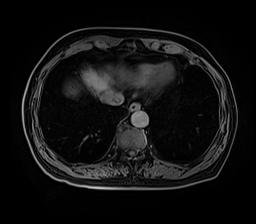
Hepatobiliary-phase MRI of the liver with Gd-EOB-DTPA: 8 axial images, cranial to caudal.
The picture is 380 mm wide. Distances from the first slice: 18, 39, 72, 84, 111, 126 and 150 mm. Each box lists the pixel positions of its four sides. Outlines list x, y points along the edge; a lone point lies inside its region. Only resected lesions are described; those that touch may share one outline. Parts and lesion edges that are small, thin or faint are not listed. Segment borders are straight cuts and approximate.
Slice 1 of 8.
Seen here: segments 4 and 8.
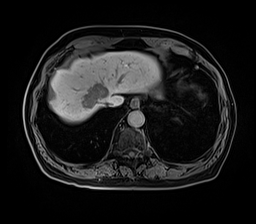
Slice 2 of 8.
Seen here: segments 1, 2, 4, 7 and 8. Hepatic lesion at left=82, top=84, right=109, bottom=108, in segment 8, extending into segment 4, longest diameter 46 mm here, darker than the surrounding parenchyma.
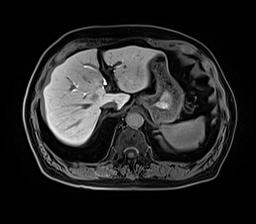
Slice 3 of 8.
Seen here: segments 1, 3, 4, 7 and 8. Hepatic lesion at left=91, top=94, right=99, bottom=100, in segment 8, longest diameter 14 mm here, hypointense to the surrounding liver.
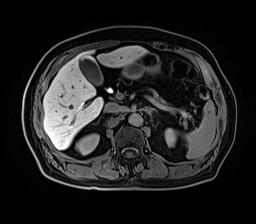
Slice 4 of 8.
Seen here: segments 3, 5 and 6.
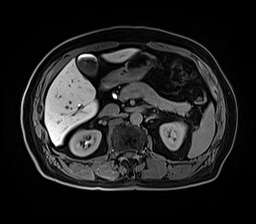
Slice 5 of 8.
Seen here: segments 3, 5 and 6.
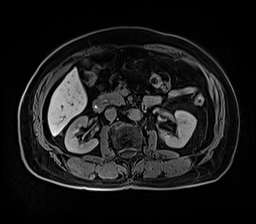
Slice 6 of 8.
Seen here: segments 5 and 6.
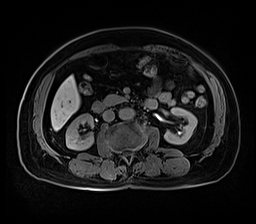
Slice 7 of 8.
Seen here: the liver.
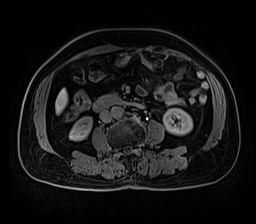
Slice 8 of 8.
Seen here: the liver.
Overall: hepatic lesion in segment 8, up to 47 mm across; later resected. Pathology after resection: intrahepatic cholangiocarcinoma.